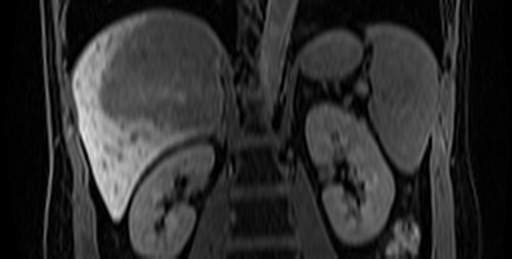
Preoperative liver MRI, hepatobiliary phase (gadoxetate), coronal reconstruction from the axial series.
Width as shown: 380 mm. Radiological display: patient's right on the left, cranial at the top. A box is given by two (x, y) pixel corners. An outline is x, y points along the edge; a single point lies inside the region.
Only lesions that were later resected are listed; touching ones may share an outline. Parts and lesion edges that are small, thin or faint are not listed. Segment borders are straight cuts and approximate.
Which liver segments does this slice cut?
Couinaud segments VI and VII.
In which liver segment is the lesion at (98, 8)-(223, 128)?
Couinaud segment VII, extending into Couinaud segment VI.
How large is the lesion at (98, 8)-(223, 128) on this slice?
About 103 mm.
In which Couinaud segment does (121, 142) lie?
Couinaud segment VI.
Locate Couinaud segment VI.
Outline (78, 109) (218, 109) (223, 116) (215, 120) (206, 133) (190, 133) (188, 137) (172, 141) (170, 145) (160, 149) (141, 171) (121, 217) (113, 218) (100, 193) (90, 164) (88, 150) (80, 132).
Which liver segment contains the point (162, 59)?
Couinaud segment VII.
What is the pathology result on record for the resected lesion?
Hepatocellular carcinoma.